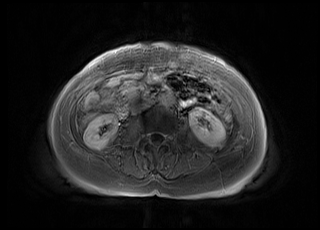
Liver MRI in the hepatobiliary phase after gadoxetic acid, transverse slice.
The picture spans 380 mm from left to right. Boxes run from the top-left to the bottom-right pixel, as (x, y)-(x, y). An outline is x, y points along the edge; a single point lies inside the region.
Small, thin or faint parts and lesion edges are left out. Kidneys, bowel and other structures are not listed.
The right back muscle group (paraspinal) lies at (139, 168). The left back muscle group (paraspinal) lies at (162, 148)-(210, 178).